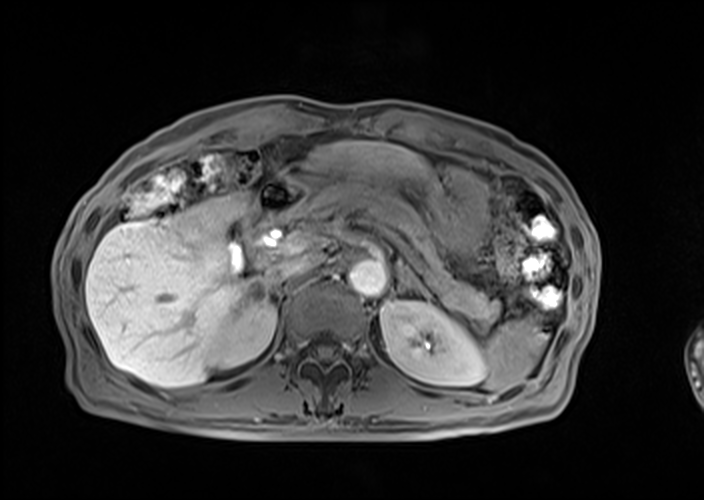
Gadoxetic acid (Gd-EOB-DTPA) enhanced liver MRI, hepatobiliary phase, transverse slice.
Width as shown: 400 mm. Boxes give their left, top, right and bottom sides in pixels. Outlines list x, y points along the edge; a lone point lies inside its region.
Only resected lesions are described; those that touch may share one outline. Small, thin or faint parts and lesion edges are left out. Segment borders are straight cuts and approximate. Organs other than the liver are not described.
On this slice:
- Segment III: (373, 156)
- Segment IV: (213, 217)
- Segment V: (148, 260)
- Segment VI: (165, 342)
This slice passes through no resected lesion.